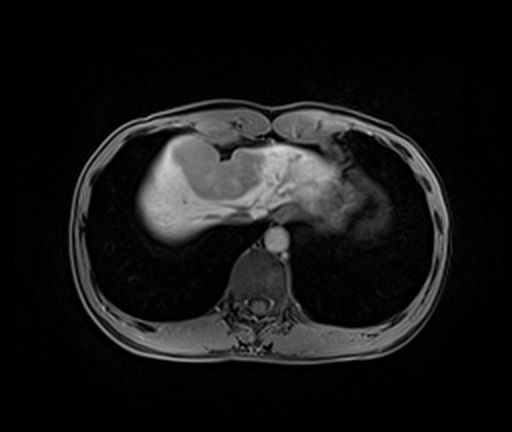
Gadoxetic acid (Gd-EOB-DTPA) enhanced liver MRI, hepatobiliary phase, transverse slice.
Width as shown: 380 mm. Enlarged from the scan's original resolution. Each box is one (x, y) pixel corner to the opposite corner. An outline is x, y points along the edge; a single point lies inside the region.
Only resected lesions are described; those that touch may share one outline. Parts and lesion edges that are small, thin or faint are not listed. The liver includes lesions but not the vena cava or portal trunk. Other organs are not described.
The liver is seen at (140, 138) to (335, 237). The hepatic lesion lies at (172, 138) to (263, 199), 71 mm across on this slice, darker than the surrounding parenchyma.